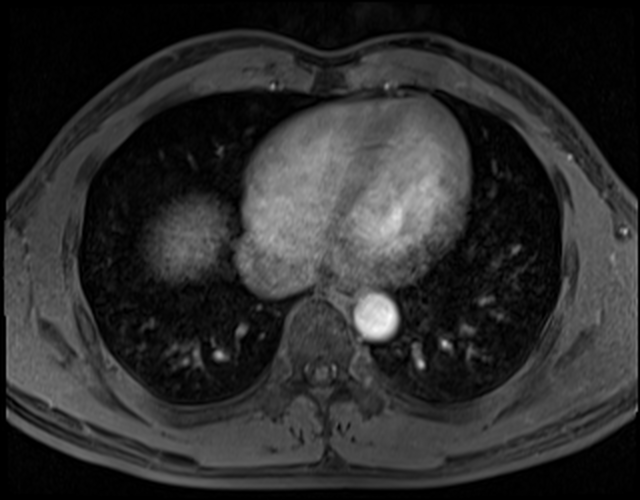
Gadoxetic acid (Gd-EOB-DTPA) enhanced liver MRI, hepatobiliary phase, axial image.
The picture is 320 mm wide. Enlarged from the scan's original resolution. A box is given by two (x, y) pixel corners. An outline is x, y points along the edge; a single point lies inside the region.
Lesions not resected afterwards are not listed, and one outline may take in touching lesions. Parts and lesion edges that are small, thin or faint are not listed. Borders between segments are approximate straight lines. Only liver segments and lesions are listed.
{"S8": "(188, 238)"}
This slice passes through no resected lesion.